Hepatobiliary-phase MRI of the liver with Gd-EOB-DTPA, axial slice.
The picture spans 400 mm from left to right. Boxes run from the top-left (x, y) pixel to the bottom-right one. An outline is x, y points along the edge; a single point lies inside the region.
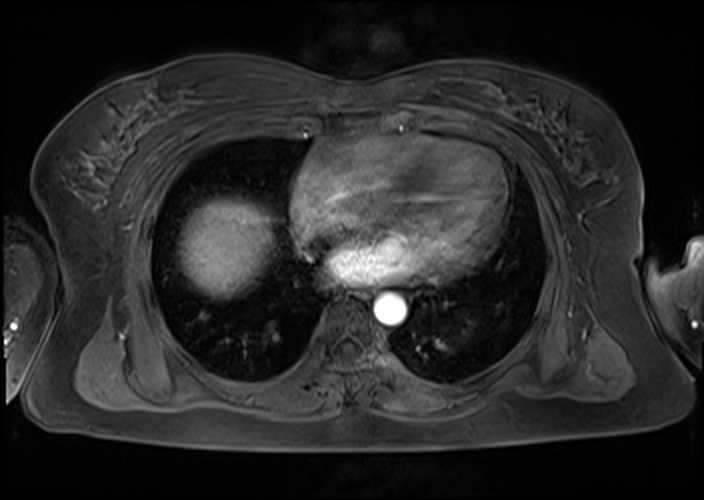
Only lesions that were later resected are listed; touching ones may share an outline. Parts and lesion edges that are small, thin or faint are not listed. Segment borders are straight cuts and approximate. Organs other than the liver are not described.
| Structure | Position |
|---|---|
| segment VII | outline 184,232 275,247 249,285 235,293 218,293 200,285 188,273 184,265 |
| segment VIII | outline 218,200 239,200 257,208 273,228 275,245 184,231 194,212 |
| liver lesion | (184, 206) to (275, 287); lying in segment VII, extending into segment VIII; measuring 53 mm on this slice |